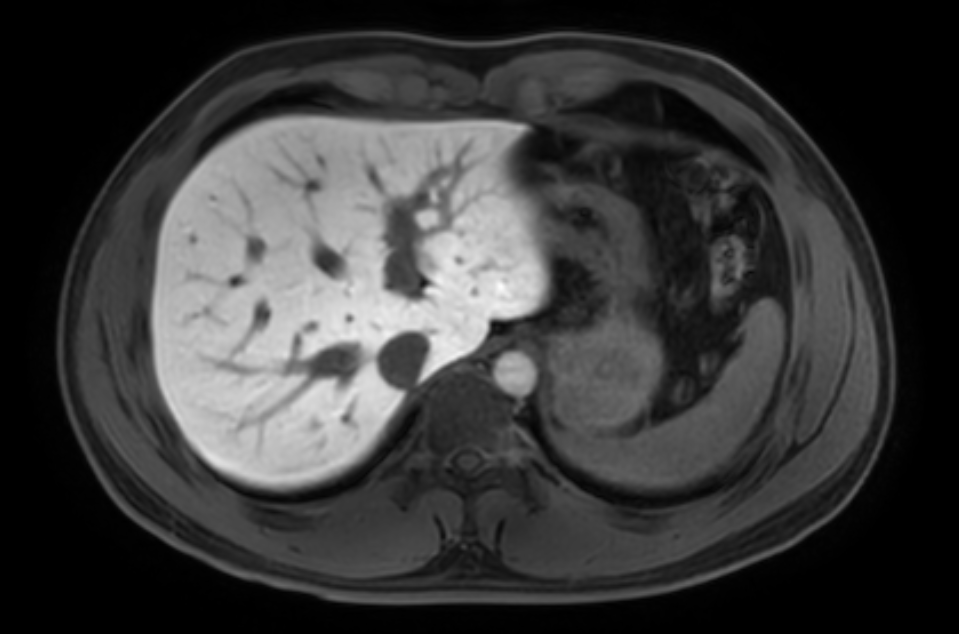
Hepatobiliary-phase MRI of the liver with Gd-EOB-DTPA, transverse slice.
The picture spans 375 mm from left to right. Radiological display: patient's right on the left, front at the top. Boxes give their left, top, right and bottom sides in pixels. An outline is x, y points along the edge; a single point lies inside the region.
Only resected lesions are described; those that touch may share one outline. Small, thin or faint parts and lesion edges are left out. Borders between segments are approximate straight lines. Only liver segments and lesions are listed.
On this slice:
- Segment I: outline (423, 294) (444, 296) (488, 319) (486, 337) (472, 353) (435, 371) (425, 369) (427, 340) (422, 334) (400, 332) (395, 321) (400, 299)
- Segment III: outline (450, 120) (504, 120) (522, 130) (508, 150) (508, 177) (529, 207) (545, 271) (543, 298) (527, 314) (489, 321) (456, 300) (425, 293) (429, 278) (423, 230) (416, 220) (418, 203) (412, 197) (395, 202) (386, 123)
- Segment IV: outline (292, 116) (376, 120) (387, 125) (396, 204) (385, 230) (385, 282) (403, 296) (394, 308) (399, 330) (208, 158) (235, 134) (265, 120)
- Segment VII: outline (372, 358) (387, 385) (399, 390) (394, 412) (358, 460) (316, 481) (294, 485) (253, 483) (212, 465) (183, 433) (157, 380) (157, 367) (337, 360) (351, 372) (361, 360)
- Segment VIII: outline (205, 157) (399, 331) (376, 357) (361, 359) (362, 355) (347, 353) (307, 362) (155, 364) (157, 239) (173, 196)
No lesion that was later resected is cut by this slice.